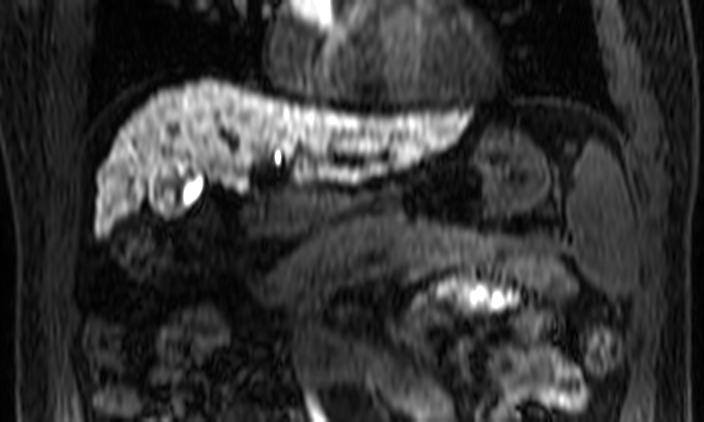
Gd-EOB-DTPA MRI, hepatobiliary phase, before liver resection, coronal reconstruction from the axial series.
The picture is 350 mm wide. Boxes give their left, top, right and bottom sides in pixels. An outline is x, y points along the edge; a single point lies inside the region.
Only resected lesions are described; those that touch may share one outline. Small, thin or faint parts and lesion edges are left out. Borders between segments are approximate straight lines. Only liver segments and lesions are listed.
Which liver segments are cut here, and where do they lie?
Segment II is seen at left=278, top=104, right=475, bottom=164. Segment III lies at left=298, top=165, right=391, bottom=184. Segment IV: left=172, top=80, right=289, bottom=188. Segment V occupies left=96, top=185, right=141, bottom=232. Segment VIII occupies left=98, top=88, right=185, bottom=184.
No resected lesion lies on this slice.